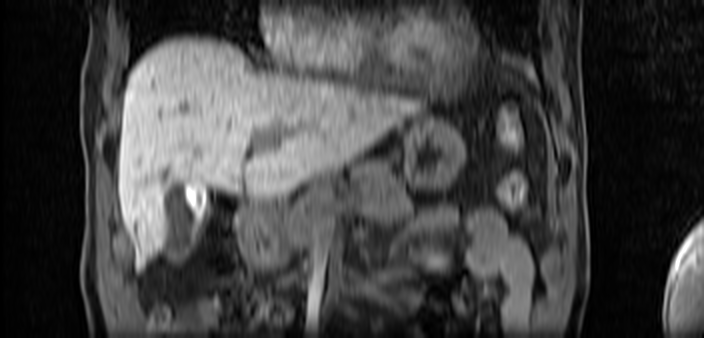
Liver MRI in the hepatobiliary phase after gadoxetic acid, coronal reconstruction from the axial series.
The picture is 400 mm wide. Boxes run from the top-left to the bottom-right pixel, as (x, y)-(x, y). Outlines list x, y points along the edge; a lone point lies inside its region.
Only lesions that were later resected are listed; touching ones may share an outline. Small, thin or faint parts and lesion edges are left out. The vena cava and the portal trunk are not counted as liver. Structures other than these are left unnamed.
The liver occupies outline (167, 37) (220, 37) (239, 48) (249, 74) (314, 79) (317, 85) (339, 85) (355, 95) (427, 104) (405, 115) (398, 126) (389, 126) (344, 168) (285, 189) (272, 210) (249, 200) (244, 184) (239, 194) (216, 194) (199, 179) (174, 179) (163, 196) (169, 217) (165, 230) (173, 236) (137, 274) (118, 188) (124, 91) (130, 70).